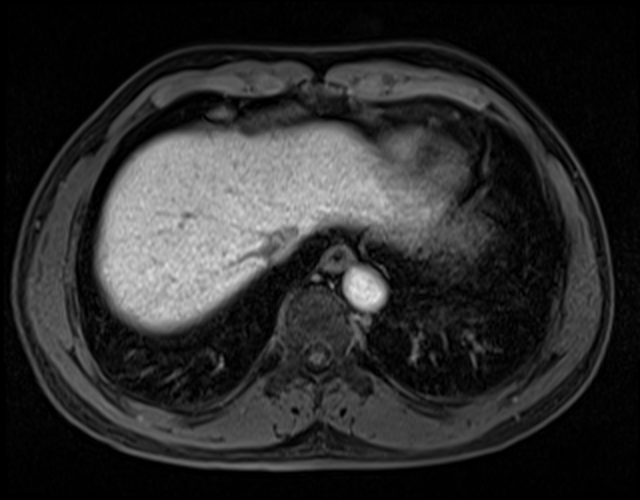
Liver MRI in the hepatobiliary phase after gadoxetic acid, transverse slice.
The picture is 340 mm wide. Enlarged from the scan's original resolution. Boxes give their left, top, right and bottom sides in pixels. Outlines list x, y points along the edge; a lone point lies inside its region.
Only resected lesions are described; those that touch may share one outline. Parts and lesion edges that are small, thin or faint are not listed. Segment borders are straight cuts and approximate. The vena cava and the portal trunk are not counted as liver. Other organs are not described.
{"liver": "left=98, top=126, right=437, bottom=329"}